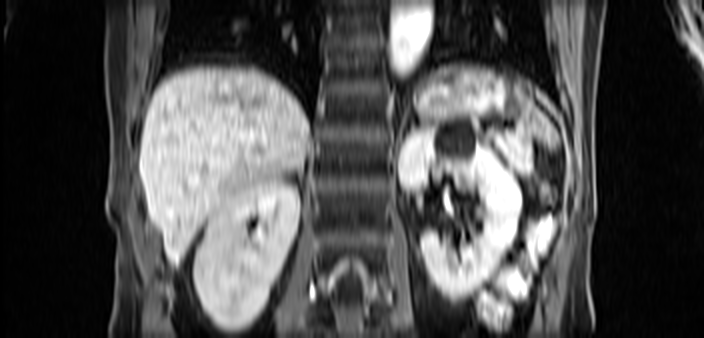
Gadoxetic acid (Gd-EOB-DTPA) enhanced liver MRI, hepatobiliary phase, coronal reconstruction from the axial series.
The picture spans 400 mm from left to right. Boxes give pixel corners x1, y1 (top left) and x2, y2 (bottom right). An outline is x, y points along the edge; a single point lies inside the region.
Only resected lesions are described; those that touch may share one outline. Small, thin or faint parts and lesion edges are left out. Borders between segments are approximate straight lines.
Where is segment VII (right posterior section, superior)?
Outline 203,63 214,63 217,69 254,69 257,74 274,79 293,96 303,112 307,122 305,146 142,147 146,117 160,85 177,69 200,69.
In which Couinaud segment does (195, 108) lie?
Segment VII (right posterior section, superior).
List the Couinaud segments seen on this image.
Segments VI and VII.